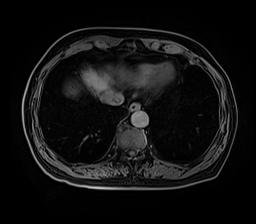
Gadoxetic acid (Gd-EOB-DTPA) enhanced liver MRI, hepatobiliary phase: 8 axial images, cranial to caudal.
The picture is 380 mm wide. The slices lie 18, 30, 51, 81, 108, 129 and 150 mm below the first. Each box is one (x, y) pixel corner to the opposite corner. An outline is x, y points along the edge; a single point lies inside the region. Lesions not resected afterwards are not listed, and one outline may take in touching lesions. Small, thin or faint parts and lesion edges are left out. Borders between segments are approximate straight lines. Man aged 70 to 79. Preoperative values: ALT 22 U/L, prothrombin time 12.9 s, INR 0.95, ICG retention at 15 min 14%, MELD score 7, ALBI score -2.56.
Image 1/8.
Shows segments 4 and 8.
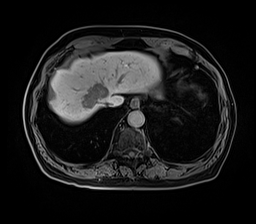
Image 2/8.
Shows segments 1, 2, 4, 7 and 8. Lesion at (82, 84) to (109, 108), in segment 8, extending into segment 4, 46 mm across on this slice, hypointense relative to the liver.
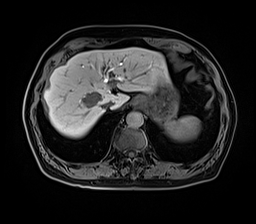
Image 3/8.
Shows segments 1, 2, 4, 7 and 8. Lesion at (82, 92) to (102, 107), lying in segment 8, 32 mm across on this slice, hypointense to the surrounding liver.
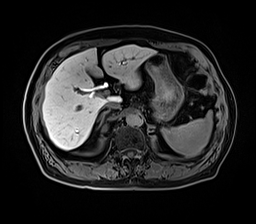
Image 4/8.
Shows segments 1, 3, 4, 5 and 6.
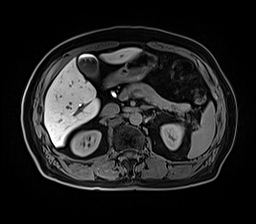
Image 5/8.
Shows segments 3, 5 and 6.
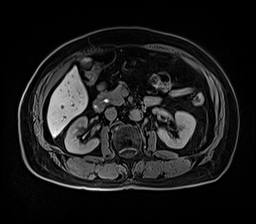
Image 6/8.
Shows segments 5 and 6.
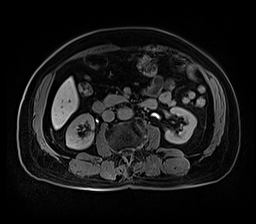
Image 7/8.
Shows the liver.
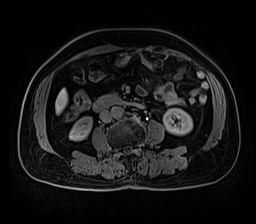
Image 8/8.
Shows the liver.
Overall: lesion in segment 8, up to 47 mm across; later resected. Pathology after resection: intrahepatic cholangiocarcinoma.
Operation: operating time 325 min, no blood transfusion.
Outcome: no grade B/C post-hepatectomy liver failure.